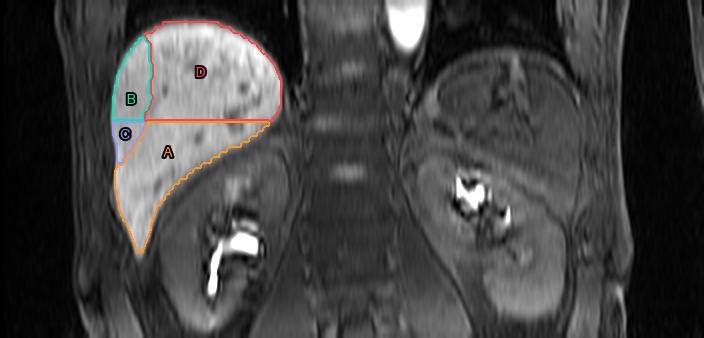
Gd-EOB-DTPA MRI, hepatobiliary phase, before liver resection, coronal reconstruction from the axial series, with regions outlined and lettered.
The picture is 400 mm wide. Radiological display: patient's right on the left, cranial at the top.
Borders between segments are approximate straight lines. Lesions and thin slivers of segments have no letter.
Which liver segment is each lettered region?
A: segment VI
B: segment VIII
C: segment V
D: segment VII